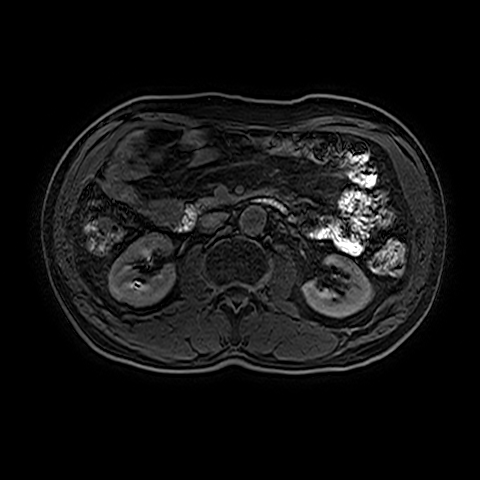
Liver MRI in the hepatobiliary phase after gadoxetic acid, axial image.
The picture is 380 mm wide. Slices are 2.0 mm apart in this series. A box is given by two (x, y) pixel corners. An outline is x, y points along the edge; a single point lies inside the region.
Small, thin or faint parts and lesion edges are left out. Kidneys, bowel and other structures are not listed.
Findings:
- Right paraspinal musculature: (128, 303)-(231, 359)
- Left paraspinal musculature: (242, 311)-(338, 360)